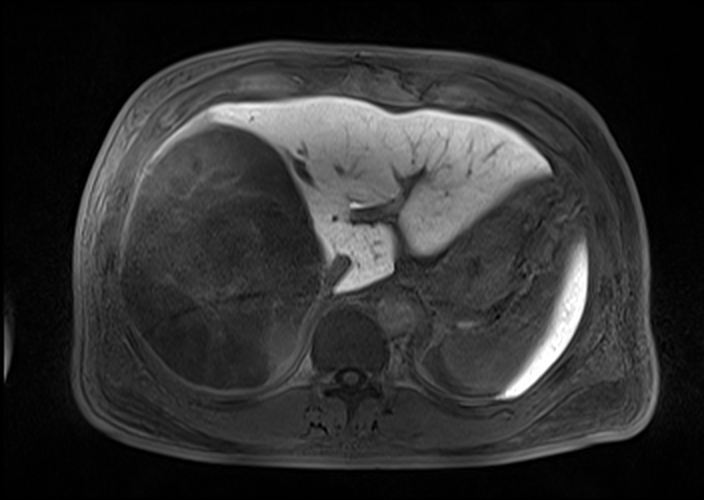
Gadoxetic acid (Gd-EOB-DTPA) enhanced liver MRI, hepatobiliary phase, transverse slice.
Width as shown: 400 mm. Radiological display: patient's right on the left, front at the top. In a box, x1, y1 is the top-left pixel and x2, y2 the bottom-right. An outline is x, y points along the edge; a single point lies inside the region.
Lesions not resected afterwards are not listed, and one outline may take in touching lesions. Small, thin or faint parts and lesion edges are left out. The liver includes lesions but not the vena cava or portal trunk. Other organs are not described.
The liver lies at outline 306,96 347,96 388,114 439,108 493,118 553,173 508,189 431,257 412,249 400,223 426,166 400,177 397,195 349,212 350,226 391,228 393,271 334,293 352,265 338,255 283,381 249,395 196,391 142,349 116,295 142,166 214,104 and outline 582,240 587,248 587,295 581,321 569,345 523,393 509,399 496,399 494,396 499,396 510,385 510,380 544,337 570,252 574,244. The spleen lies at outline 544,278 551,280 553,288 551,305 543,316 545,325 501,383 493,387 470,387 458,383 442,369 438,355 440,344 457,338 458,334 477,334 479,338 503,328 526,292. Focal liver lesion: outline 212,124 245,128 265,138 287,158 311,204 329,258 323,293 305,316 289,373 277,385 249,395 218,395 190,387 168,373 144,347 120,297 120,256 130,214 148,178 180,140, measuring 156 mm on this slice, hypointense to the surrounding liver.